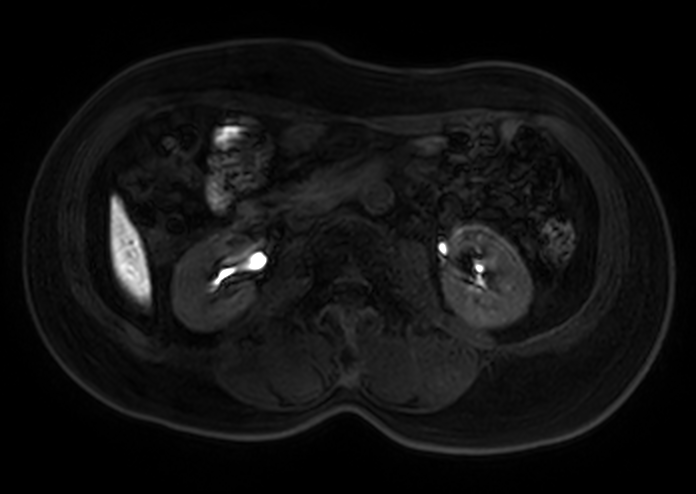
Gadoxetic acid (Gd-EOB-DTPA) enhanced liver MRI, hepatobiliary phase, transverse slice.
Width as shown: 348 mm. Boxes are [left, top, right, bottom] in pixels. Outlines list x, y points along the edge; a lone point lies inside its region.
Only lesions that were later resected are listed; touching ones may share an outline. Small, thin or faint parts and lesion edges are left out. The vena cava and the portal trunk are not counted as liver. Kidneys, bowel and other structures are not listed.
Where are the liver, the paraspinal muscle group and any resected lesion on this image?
The liver lies at outline 114,192 125,210 129,225 135,228 137,239 143,246 145,273 151,290 151,307 136,301 116,277 108,231 108,206. Right paraspinal muscle group: outline 274,328 319,334 337,352 329,385 321,395 303,405 276,405 273,409 252,405 214,379 214,362 220,354. The left paraspinal muscle group lies at outline 376,318 385,322 381,331 386,336 397,336 409,322 416,332 439,330 457,342 475,364 469,381 439,405 404,405 372,393 364,385 362,334.
This slice passes through no resected lesion.